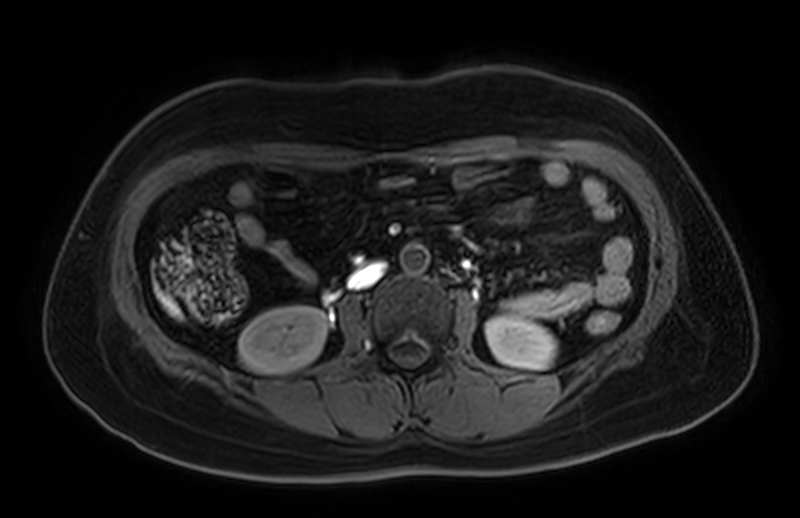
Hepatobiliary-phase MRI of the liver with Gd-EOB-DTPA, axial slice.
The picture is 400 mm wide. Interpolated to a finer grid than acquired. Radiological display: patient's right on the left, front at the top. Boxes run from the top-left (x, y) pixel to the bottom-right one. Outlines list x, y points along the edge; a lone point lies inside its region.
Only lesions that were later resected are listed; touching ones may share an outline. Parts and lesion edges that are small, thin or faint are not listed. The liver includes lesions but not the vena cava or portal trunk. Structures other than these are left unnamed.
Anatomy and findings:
- Right paraspinal musculature: (254, 376) to (401, 437)
- Left paraspinal musculature: (420, 368) to (559, 437)